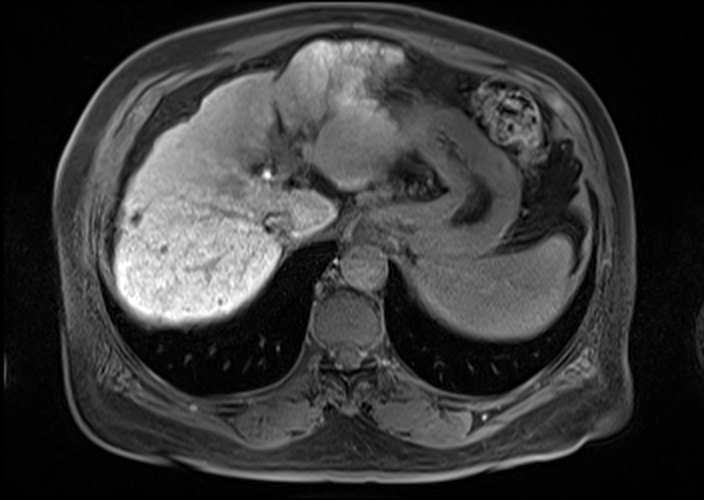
Hepatobiliary-phase MRI of the liver with Gd-EOB-DTPA, axial image.
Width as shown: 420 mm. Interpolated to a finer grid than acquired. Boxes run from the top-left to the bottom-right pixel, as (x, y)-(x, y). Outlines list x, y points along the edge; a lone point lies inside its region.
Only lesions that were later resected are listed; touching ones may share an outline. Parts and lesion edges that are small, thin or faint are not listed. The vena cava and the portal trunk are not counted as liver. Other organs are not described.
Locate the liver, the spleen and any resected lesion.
The liver is seen at box (114, 38)-(403, 323). The spleen lies at outline (556, 236) (569, 244) (565, 295) (557, 311) (535, 331) (519, 335) (464, 331) (434, 311) (418, 289) (418, 276) (424, 272) (451, 272) (452, 268) (463, 272) (488, 258) (529, 252).
This slice passes through no resected lesion.